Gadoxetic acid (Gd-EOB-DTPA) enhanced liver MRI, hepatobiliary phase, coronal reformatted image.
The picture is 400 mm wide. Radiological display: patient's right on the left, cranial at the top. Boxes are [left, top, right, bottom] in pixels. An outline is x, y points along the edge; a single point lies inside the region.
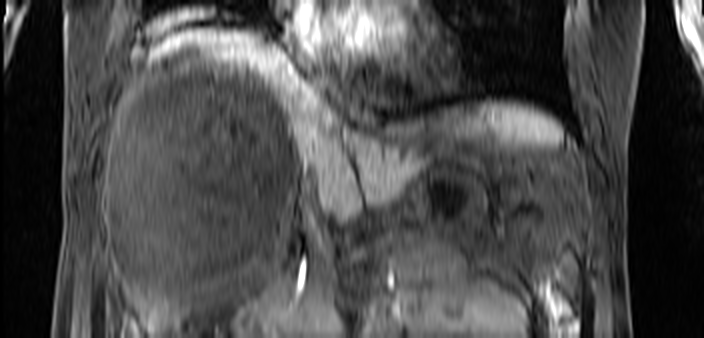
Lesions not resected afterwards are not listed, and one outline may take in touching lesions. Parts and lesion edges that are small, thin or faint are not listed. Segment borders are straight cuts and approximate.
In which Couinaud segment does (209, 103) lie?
Segment 8.
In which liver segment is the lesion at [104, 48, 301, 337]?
Segments 5 and 8.
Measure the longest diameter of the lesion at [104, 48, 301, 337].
About 173 mm.
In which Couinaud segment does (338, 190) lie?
Segment 1.
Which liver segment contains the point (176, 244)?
Segment 5.
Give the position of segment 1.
Outline 339,147 347,154 361,196 361,209 356,216 348,216 346,221 329,216 320,204 314,167 314,159 321,153.
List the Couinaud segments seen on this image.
Segments 1, 2, 3, 4, 5 and 8.
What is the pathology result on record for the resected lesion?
Hepatocellular carcinoma.